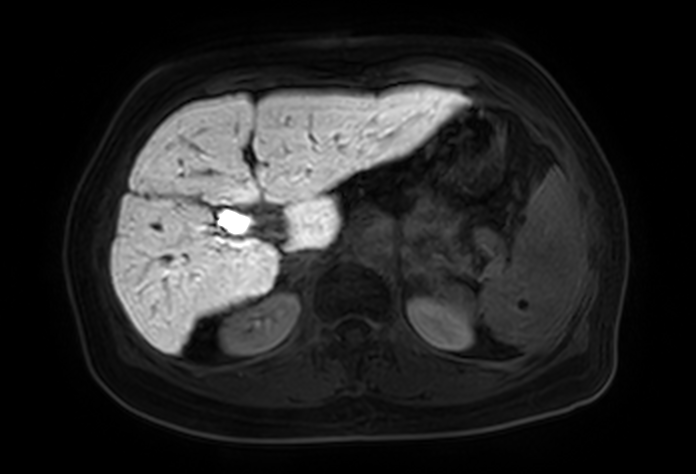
Gadoxetic acid (Gd-EOB-DTPA) enhanced liver MRI, hepatobiliary phase, axial image.
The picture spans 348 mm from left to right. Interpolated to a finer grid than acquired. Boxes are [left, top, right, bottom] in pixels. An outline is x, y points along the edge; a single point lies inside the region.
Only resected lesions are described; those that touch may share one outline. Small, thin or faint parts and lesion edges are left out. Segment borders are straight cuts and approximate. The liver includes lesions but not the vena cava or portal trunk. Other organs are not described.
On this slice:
- Liver: outline 402,86 451,88 467,103 405,153 319,194 339,214 325,247 282,249 293,201 200,197 218,232 277,250 273,281 196,317 175,353 136,329 112,281 120,198 178,108 245,94 257,110 274,94 377,98
- Spleen: outline 548,174 559,174 575,200 581,261 557,323 539,341 506,343 494,337 486,323 482,296 516,259 528,229 530,200
This slice passes through no resected lesion.